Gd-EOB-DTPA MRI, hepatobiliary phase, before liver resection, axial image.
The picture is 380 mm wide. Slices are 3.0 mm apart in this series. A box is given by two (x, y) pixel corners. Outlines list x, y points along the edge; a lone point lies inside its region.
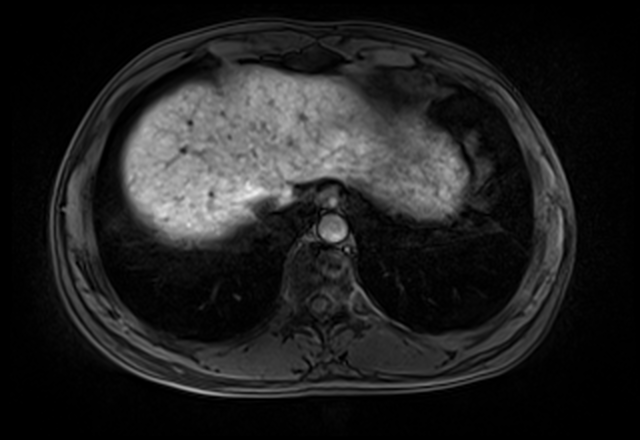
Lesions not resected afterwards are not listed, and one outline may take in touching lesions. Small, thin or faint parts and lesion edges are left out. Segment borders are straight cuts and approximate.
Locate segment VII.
Outline (128, 192) (249, 204) (249, 215) (229, 231) (209, 239) (168, 239) (140, 217).
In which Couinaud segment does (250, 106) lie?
Segment IV.
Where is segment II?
Outline (292, 76) (335, 78) (384, 116) (409, 118) (418, 126) (445, 130) (453, 147) (471, 166) (457, 207) (436, 219) (420, 215) (405, 203) (392, 207) (363, 187) (337, 177) (290, 183) (288, 114).
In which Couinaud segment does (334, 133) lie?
Segment II.
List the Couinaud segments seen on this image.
Segments I, II, IV, VII and VIII.